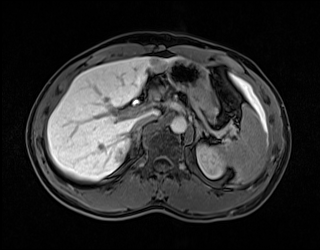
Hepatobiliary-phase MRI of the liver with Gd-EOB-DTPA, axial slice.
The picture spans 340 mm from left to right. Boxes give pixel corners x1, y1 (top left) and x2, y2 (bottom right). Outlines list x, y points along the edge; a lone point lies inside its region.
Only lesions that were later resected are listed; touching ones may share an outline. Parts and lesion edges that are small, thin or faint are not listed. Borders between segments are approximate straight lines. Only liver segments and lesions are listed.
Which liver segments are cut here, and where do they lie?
Segment III lies at outline 147,57 156,57 160,59 174,58 167,62 166,67 162,71 154,72 152,69 152,67 148,66 148,58 and outline 231,74 232,74 238,79 245,82 250,87 252,93 262,107 262,110 265,118 266,129 265,129 263,125 263,122 257,110 252,105 244,91 233,79 231,76. Segment IV lies at outline 135,57 146,57 147,67 145,69 145,76 139,91 125,102 98,66. Segment V: outline 94,67 100,69 124,102 121,105 111,105 107,109 108,114 112,116 116,122 134,119 133,124 124,127 48,132 50,117 74,79 81,73. Segment VI: outline 125,127 131,127 127,132 128,145 123,159 111,172 98,179 83,178 65,171 58,165 51,153 48,133. Hepatic lesion 1 occupies x1=113 y1=147 x2=124 y2=162, lying in segment VI, 19 mm across on this slice, hypointense relative to the liver. Hepatic lesion 2 lies at x1=149 y1=57 x2=167 y2=72, longest diameter 21 mm here, hypointense to the surrounding liver.